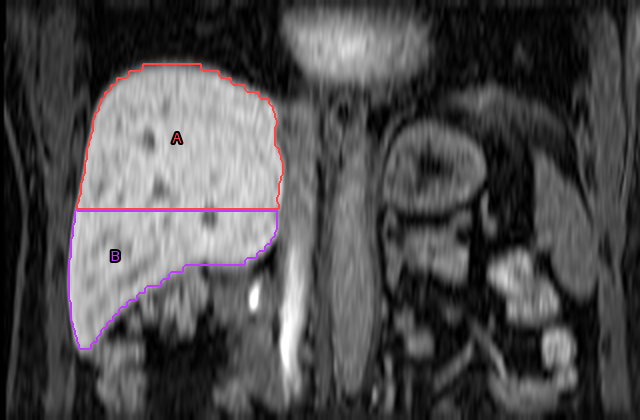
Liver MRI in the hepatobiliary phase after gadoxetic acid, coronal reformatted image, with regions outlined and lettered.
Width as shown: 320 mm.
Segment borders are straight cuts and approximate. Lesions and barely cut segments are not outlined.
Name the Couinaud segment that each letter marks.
A: segment VIII
B: segment V